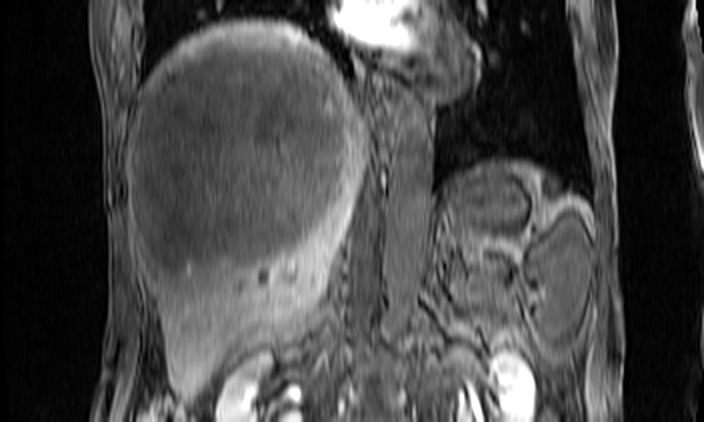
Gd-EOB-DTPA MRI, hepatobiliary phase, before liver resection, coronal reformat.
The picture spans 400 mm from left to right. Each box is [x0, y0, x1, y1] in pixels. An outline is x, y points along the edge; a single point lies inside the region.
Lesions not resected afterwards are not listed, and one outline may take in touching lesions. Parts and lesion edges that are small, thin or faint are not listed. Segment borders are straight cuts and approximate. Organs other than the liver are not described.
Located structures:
- Segment V (right anterior section, inferior): outline 147,274 280,274 281,283 271,288 283,301 291,302 291,311 299,312 299,325 289,326 286,337 264,337 262,342 233,352 209,375 204,389 192,400 181,400 168,378 162,302
- Segment VI (right posterior section, inferior): outline 283,274 327,275 325,294 313,315 309,317 306,331 288,331 289,327 300,325 300,312 291,310 292,302 283,300 272,288 273,285 282,283
- Segment VII (right posterior section, superior): outline 354,148 363,159 363,172 331,272 284,273 288,265 254,241 260,235 258,217 240,204 242,196 254,195 290,164
- Segment VIII (right anterior section, superior): outline 245,16 294,21 329,54 357,117 357,152 305,157 241,196 239,204 257,217 253,241 287,265 282,274 145,274 128,235 126,159 146,80 191,32
- Hepatic lesion: outline 221,26 286,26 317,48 329,83 347,91 339,101 351,117 347,183 292,252 251,268 242,284 207,284 167,305 132,246 136,133 164,69; lying in segment VIII with extension into segment VII; 172 mm across on this slice; hypointense to the surrounding liver